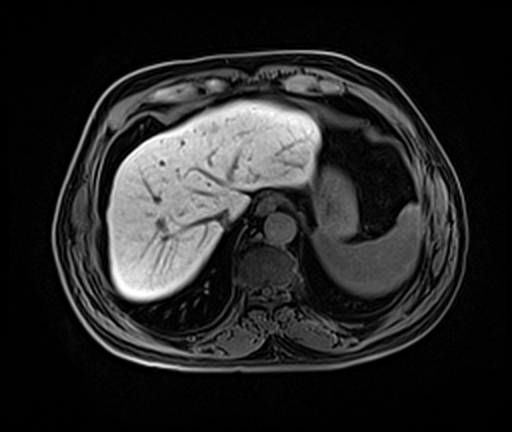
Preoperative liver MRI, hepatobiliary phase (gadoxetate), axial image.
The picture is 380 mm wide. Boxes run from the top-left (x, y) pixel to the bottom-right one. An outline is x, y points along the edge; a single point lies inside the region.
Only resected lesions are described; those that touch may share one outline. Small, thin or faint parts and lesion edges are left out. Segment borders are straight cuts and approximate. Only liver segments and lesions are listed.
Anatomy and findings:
- Segment 1: outline 230,188 233,188 238,192 243,192 249,198 249,205 247,206 247,209 244,209 233,221 230,221 228,208 226,207 228,198 230,197
- Segment 2: outline 232,102 275,102 307,112 315,120 319,130 319,141 315,148 317,165 313,175 305,183 295,187 260,185 249,191 230,187 194,118
- Segment 4: outline 190,120 195,120 209,151 213,154 227,182 229,197 216,197 120,171 124,158 132,150 139,148 150,138
- Segment 7: outline 212,220 225,231 209,250 197,275 181,291 157,299 134,299 124,295 116,287 110,271 110,252
- Segment 8: outline 116,172 133,174 216,198 227,198 227,203 217,215 207,218 211,221 110,251 110,226 106,208 112,197 112,184